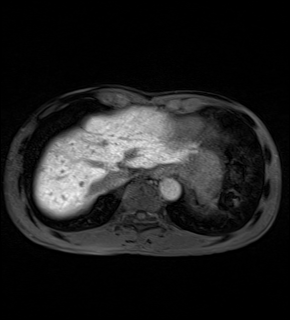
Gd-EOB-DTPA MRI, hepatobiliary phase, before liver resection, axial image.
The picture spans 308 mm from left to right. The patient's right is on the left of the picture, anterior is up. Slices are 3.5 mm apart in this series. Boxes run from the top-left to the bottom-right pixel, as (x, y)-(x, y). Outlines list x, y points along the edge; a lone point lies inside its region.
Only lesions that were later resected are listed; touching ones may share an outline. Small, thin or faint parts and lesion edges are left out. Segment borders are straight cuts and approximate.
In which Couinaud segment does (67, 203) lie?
Segment VII.
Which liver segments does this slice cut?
Segments II, IV, VII and VIII.
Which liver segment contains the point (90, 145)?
Segment IV.
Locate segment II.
Outline (133, 108) (150, 108) (163, 114) (170, 127) (170, 141) (178, 148) (187, 148) (188, 152) (186, 156) (178, 161) (159, 162) (148, 167) (129, 166) (120, 162) (116, 163) (99, 116) (113, 116).
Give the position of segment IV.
Outline (93, 117) (98, 117) (116, 164) (114, 167) (107, 168) (49, 151) (51, 145) (55, 141) (75, 130) (83, 129) (87, 122).